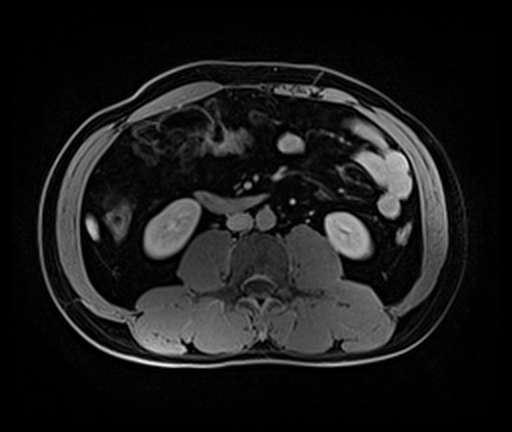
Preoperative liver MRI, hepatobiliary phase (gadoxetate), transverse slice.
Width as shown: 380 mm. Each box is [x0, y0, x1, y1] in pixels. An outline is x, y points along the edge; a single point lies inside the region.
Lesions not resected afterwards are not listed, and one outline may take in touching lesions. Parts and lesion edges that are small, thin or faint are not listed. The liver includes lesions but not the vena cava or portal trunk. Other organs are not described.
{"right paraspinal muscle group (erector spinae)": "outline 202,300 219,300 224,306 241,306 249,310 249,343 240,345 239,351 232,353 202,351 190,341 181,353 156,353 134,339 134,324 142,316", "left paraspinal muscle group (erector spinae)": "outline 326,300 333,300 338,308 383,312 393,324 389,339 363,351 346,351 339,339 334,339 321,351 298,351 270,341 274,333 274,308 285,308 289,312 300,306 315,308"}
This slice passes through no resected lesion.